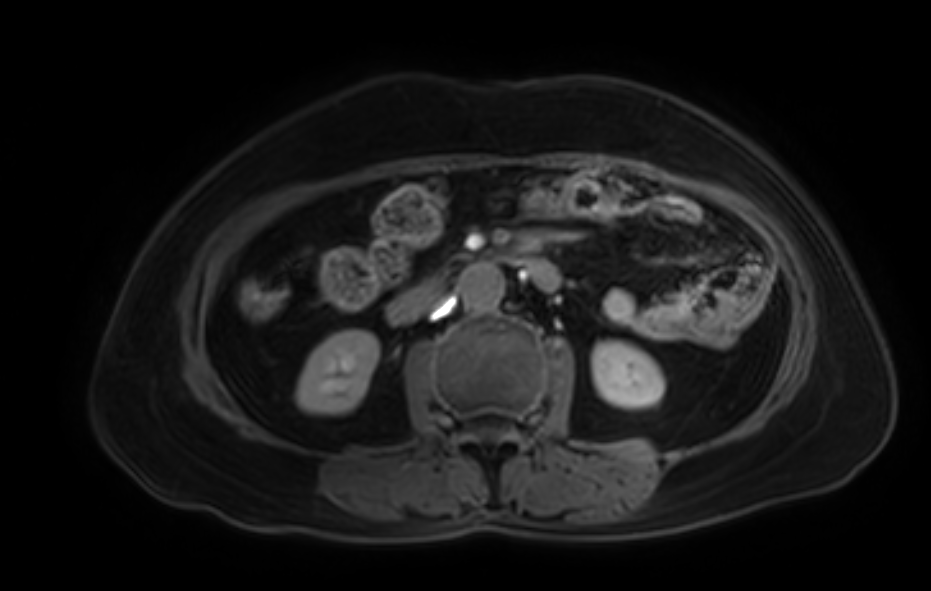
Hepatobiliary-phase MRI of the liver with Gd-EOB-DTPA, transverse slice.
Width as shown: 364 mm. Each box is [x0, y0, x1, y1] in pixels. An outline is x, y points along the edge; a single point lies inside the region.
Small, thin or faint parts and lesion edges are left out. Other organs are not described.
The right paraspinal muscle group is seen at [319, 436, 485, 520]. Left paraspinal muscle group: [502, 439, 656, 521].